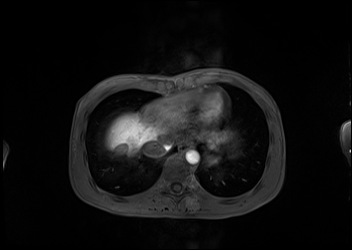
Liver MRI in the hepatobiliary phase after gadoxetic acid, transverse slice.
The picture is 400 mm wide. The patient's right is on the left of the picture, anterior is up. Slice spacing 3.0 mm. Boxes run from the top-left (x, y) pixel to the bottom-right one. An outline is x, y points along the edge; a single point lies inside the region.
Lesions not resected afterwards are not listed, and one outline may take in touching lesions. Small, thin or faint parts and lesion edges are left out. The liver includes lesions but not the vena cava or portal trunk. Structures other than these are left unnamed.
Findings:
- Liver: outline 128,113 138,114 138,116 145,125 148,138 139,149 130,152 126,158 114,159 107,152 107,150 110,150 107,143 108,129 117,118
- Focal liver lesion: outline 121,143 125,143 128,145 128,155 124,159 114,159 108,154 107,150 113,151 115,147; longest diameter 26 mm here; hypointense relative to the liver